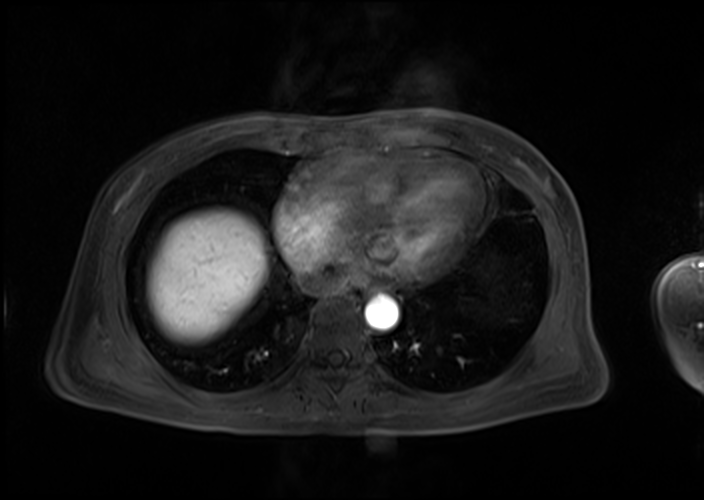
Hepatobiliary-phase MRI of the liver with Gd-EOB-DTPA, transverse slice.
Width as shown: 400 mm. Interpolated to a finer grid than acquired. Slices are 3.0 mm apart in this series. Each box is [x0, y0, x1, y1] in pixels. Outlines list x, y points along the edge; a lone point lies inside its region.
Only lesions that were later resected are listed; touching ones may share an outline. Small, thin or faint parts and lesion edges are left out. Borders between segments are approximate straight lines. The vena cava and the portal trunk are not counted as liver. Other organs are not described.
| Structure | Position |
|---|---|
| liver | [146, 212, 265, 345] |